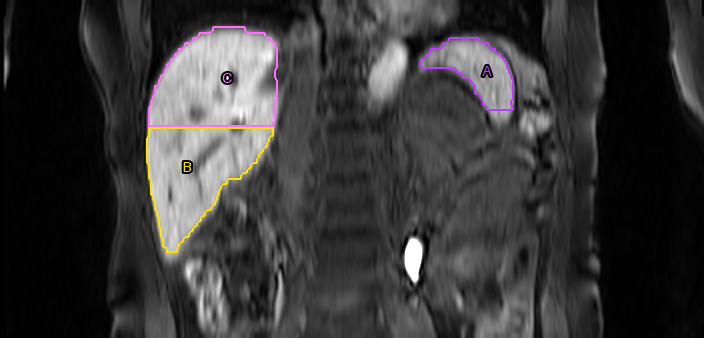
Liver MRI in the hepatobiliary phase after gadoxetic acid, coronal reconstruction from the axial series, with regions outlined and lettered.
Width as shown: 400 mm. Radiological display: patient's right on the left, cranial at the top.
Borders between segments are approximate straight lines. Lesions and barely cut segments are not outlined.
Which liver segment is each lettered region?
A: segment II (left lateral section, superior)
B: segment V (right anterior section, inferior)
C: segment VIII (right anterior section, superior)